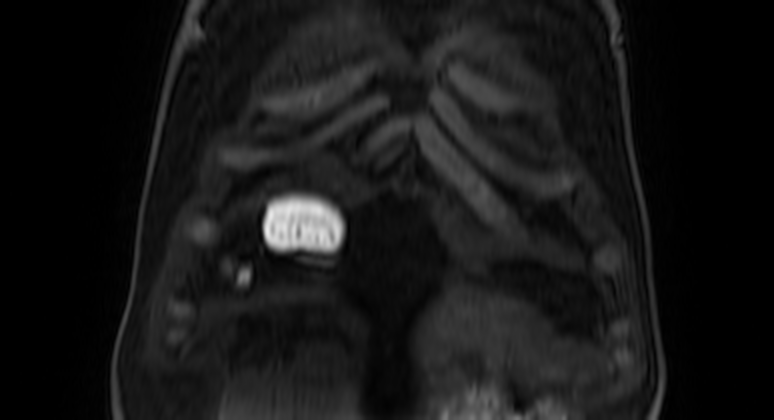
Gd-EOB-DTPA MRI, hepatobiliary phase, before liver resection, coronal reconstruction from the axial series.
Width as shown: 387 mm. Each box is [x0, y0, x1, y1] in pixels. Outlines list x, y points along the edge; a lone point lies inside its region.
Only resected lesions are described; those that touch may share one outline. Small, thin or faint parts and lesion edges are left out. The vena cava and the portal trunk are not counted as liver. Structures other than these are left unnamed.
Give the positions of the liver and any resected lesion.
The liver lies at [260, 192, 351, 255].
No resected lesion lies on this slice.